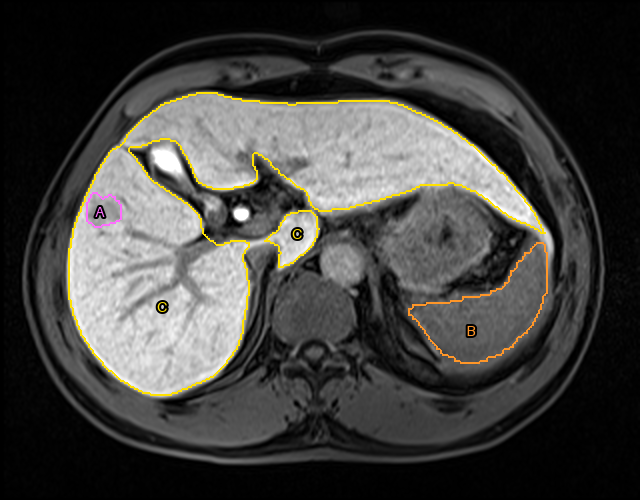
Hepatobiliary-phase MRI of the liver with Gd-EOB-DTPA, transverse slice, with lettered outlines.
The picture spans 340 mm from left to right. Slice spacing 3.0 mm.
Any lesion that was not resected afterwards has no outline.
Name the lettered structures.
A: liver lesion (later resected)
B: spleen
C: liver